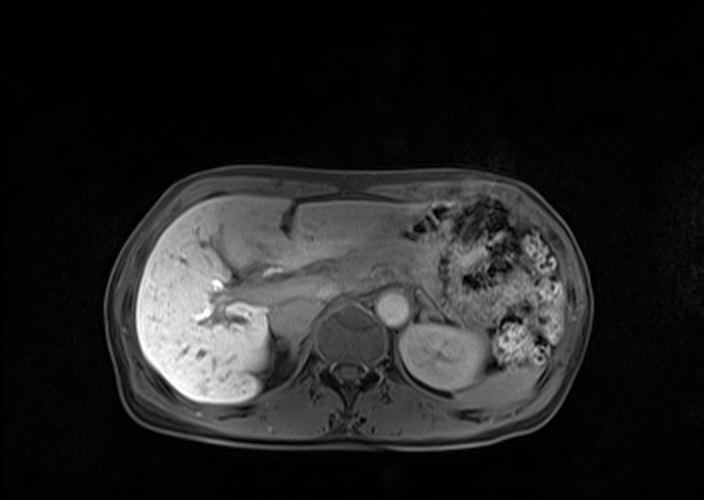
Gadoxetic acid (Gd-EOB-DTPA) enhanced liver MRI, hepatobiliary phase, transverse slice.
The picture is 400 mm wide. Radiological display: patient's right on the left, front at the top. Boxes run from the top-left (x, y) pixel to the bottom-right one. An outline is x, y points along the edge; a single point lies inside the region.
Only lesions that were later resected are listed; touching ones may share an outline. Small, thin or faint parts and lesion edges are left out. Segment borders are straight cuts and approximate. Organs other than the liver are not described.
Segment 1: (328, 289). Segment 3: outline 318,202 389,202 417,204 417,207 373,239 344,249 341,255 302,265 300,248 292,233 292,220 302,204. Segment 4: outline 222,196 293,200 281,216 281,231 299,248 301,269 268,271 256,265 236,271 186,213 198,204. Segment 5 occupies outline 182,214 187,214 213,249 235,270 231,272 233,293 248,306 267,308 267,331 158,371 140,351 136,300 152,248 164,230. Segment 6: outline 262,332 267,332 265,361 259,369 249,372 259,380 259,393 243,403 198,403 160,375 166,368.
This slice passes through no resected lesion.